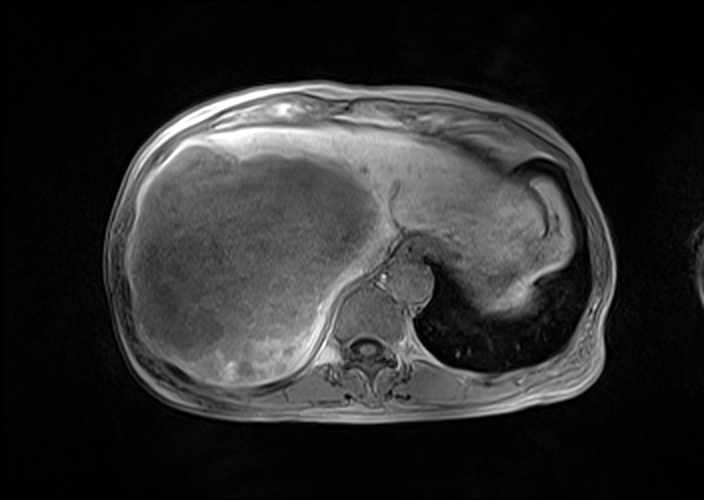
Preoperative liver MRI, hepatobiliary phase (gadoxetate), axial slice.
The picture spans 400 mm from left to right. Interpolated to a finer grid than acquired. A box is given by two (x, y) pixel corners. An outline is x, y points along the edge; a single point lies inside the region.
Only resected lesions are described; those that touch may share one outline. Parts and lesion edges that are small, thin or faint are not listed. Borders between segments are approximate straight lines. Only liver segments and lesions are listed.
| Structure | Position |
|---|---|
| segment II | (428, 187) |
| segment IV | (349, 170) |
| segment VII | (250, 332) |
| segment VIII | (222, 207) |
| lesion | (134, 142)-(377, 379); located in segments IV, VII and VIII; longest diameter 150 mm here; hypointense relative to the liver |